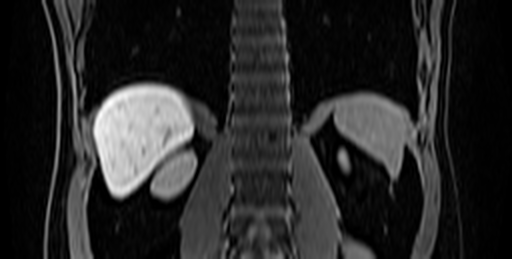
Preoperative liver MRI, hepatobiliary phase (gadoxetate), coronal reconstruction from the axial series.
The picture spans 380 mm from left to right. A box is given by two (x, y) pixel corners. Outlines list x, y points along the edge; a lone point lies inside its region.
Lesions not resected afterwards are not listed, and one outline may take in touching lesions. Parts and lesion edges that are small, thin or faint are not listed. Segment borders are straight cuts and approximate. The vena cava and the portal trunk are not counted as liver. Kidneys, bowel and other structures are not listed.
The liver is seen at (94, 85)-(193, 197). The spleen lies at (332, 97)-(405, 181).
No lesion that was later resected is cut by this slice.